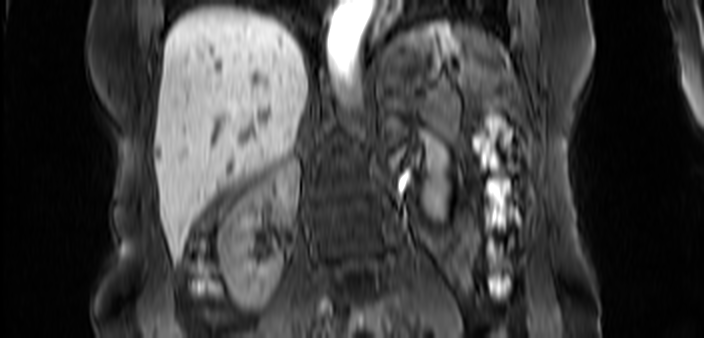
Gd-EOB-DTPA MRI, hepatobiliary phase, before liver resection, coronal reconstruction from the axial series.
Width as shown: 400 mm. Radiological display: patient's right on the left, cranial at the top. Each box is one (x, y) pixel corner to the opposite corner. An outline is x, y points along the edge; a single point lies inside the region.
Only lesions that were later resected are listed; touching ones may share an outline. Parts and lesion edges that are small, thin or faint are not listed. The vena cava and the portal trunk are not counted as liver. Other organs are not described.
Liver: outline 201,5 234,5 237,11 255,11 265,21 282,26 303,59 307,98 299,112 295,141 285,157 277,157 236,184 225,184 197,217 181,257 175,258 162,225 154,162 158,96 168,33 186,11 198,11. The spleen lies at outline 469,37 480,37 481,40 485,43 485,46 487,48 495,48 493,56 495,58 498,58 499,61 498,62 487,62 484,57 481,57 478,52 474,51 472,43 468,40.